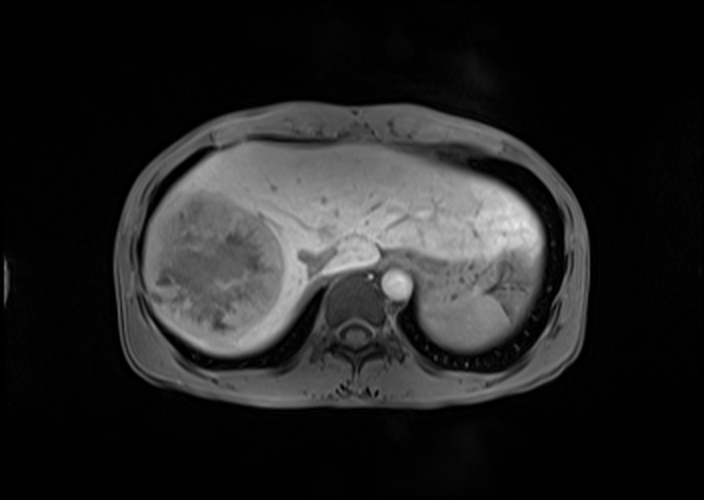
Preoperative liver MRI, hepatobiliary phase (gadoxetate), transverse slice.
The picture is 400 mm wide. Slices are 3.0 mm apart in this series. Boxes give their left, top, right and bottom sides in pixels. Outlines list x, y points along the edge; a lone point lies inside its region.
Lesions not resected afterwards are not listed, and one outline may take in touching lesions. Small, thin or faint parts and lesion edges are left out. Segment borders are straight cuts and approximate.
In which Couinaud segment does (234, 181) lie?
Segment VIII.
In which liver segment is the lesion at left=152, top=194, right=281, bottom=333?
Segment VII.
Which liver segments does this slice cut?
Segments I, II, IV, VII and VIII.
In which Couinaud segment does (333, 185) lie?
Segment IV.
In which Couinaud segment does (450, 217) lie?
Segment II.